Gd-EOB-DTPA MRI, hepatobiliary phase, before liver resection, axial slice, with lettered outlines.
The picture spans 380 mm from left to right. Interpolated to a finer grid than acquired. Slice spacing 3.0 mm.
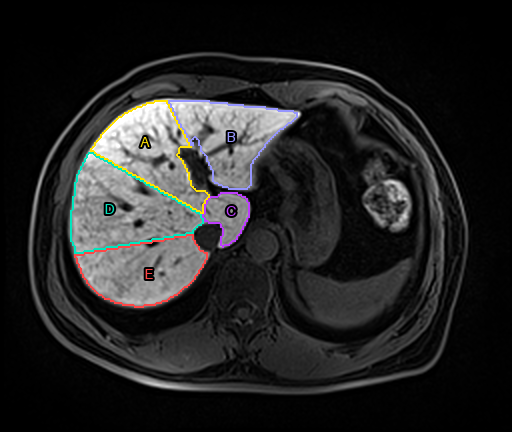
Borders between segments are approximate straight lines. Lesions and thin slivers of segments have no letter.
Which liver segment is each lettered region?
A: S4
B: S3
C: S1
D: S8
E: S7